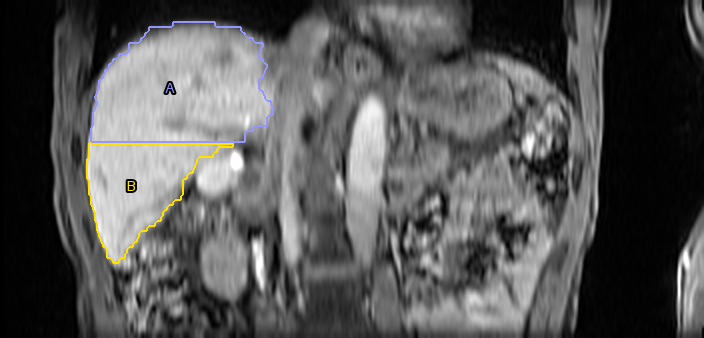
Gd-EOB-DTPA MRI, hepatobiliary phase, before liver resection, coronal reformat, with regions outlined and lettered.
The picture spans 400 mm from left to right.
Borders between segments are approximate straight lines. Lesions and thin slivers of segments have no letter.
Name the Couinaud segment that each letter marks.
A: S8
B: S5